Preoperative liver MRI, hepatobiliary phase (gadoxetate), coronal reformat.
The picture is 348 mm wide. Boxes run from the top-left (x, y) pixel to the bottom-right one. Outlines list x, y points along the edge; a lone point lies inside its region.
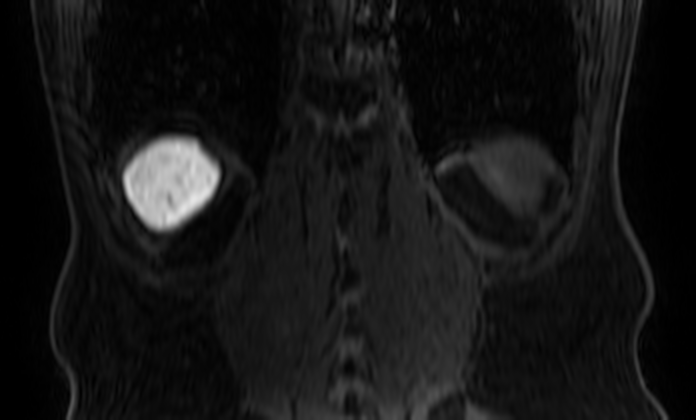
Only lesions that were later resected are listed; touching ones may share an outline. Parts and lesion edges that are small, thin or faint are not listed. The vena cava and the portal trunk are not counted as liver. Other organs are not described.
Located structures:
- Liver: outline 151,140 196,140 206,144 213,149 211,158 217,161 221,177 213,185 215,198 199,207 198,215 189,215 186,223 166,231 151,227 150,219 141,219 136,209 124,202 130,194 130,189 122,186 124,165 129,156 148,148
- Spleen: outline 501,140 524,140 553,169 548,175 537,177 535,202 522,211 507,207 476,170 478,149
No lesion that was later resected is cut by this slice.